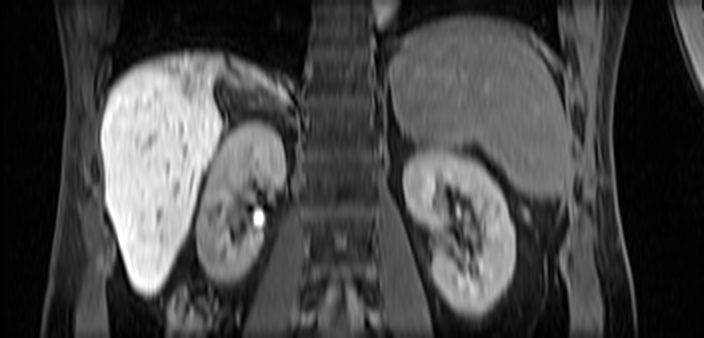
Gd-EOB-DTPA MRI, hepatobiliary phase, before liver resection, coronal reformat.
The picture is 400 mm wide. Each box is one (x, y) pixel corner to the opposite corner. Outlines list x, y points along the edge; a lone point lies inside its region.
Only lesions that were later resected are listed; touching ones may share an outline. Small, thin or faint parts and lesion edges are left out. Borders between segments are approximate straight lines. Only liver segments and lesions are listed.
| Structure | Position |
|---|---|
| Couinaud segment VI | outline 103,116 221,117 221,135 215,157 203,170 203,178 197,186 187,236 173,260 171,273 154,295 136,294 124,267 116,228 106,209 104,159 100,146 |
| Couinaud segment VII | outline 165,53 224,53 227,58 245,59 244,62 227,62 221,70 223,77 215,80 211,98 217,115 104,115 112,85 116,85 135,63 144,63 147,58 162,58 |